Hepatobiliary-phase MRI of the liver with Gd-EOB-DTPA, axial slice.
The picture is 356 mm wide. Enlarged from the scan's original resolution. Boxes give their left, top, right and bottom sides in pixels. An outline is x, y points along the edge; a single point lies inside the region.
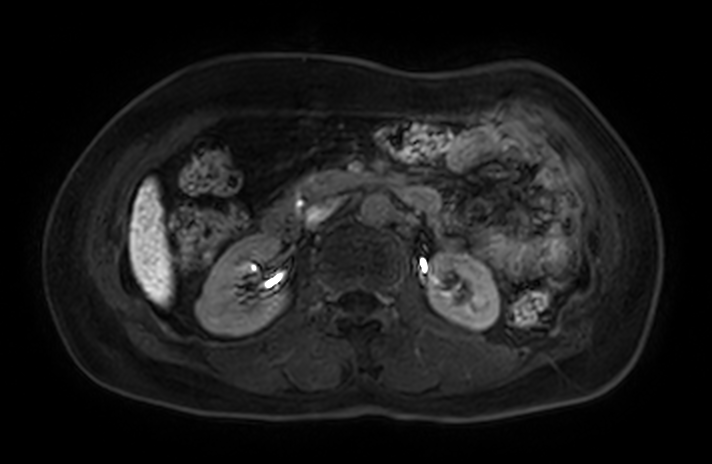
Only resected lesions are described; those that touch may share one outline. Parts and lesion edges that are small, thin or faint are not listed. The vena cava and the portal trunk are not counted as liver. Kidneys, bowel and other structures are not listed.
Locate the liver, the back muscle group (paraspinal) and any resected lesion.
The liver occupies left=130, top=182, right=169, bottom=301. Right back muscle group (paraspinal): left=208, top=330, right=355, bottom=391. The left back muscle group (paraspinal) lies at left=376, top=330, right=519, bottom=395.
No resected lesion lies on this slice.